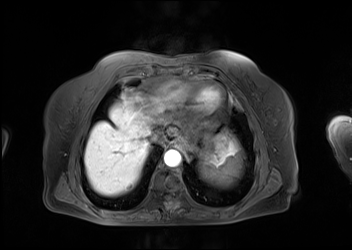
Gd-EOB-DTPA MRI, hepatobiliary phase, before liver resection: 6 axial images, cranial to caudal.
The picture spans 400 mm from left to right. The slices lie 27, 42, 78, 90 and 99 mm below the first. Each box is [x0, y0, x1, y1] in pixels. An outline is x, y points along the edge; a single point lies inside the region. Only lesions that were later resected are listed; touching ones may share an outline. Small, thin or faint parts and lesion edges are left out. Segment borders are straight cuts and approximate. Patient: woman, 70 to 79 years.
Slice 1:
Shows segments IV, VII and VIII.
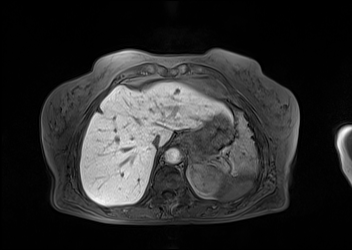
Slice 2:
Shows segments I, II, IV, VII and VIII.
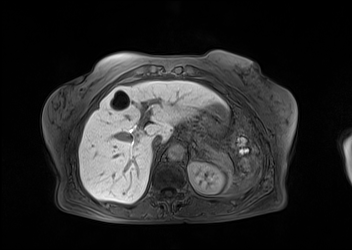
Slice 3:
Shows segments I, III, IV, VII and VIII.
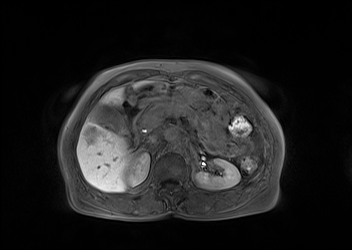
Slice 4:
Shows segments III, IV, V and VI. Lesion at [82, 125, 99, 145], in segment V, longest diameter 24 mm here, hypointense to the surrounding liver.
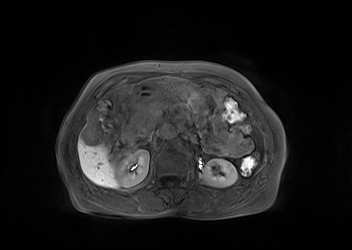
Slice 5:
Shows the liver. Lesion at [80, 123, 101, 146], 28 mm across on this slice, hypointense relative to the liver.
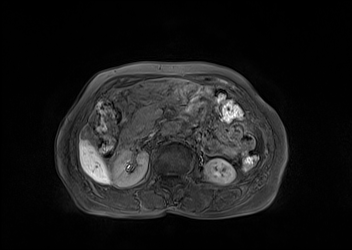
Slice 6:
Shows the liver. Lesion at outline 87,125 88,125 90,127 93,134 97,139 97,145 96,146 96,147 95,147 92,144 90,140 85,140 84,139 83,139 81,136 81,133 82,132 83,129 85,128 87,126, longest diameter 28 mm here, hypointense relative to the liver.
Impression: lesion, up to 28 mm across; later resected. Pathology after resection: hepatocellular carcinoma. Pathology of the surrounding liver: fibrosis or cirrhosis.